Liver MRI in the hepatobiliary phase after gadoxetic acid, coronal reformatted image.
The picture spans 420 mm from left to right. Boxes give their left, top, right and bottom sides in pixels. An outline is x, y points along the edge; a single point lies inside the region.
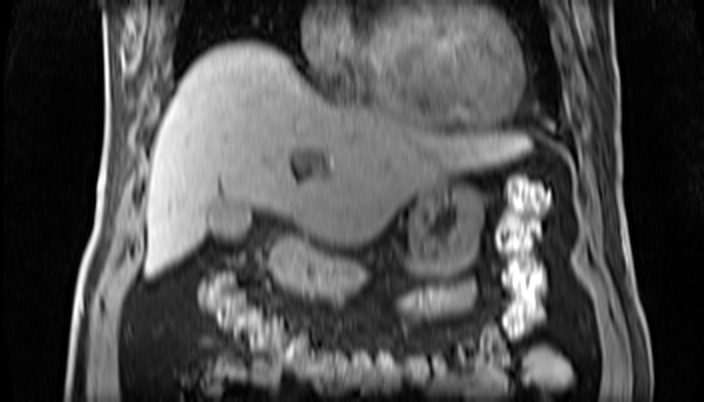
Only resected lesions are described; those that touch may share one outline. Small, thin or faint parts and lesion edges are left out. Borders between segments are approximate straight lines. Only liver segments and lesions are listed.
Segment II occupies left=320, top=111, right=531, bottom=175. Segment III is seen at left=266, top=176, right=445, bottom=240. Segment IV lies at outline (223, 45) (268, 45) (319, 104) (329, 106) (327, 149) (285, 162) (299, 186) (292, 200) (234, 200) (208, 170) (184, 159) (186, 147) (176, 137) (186, 126) (162, 124) (167, 110) (180, 109) (172, 96) (190, 66). Segment V occupies left=144, top=165, right=233, bottom=275. Segment VIII lies at outline (161, 125) (185, 126) (175, 139) (185, 147) (181, 154) (186, 165) (150, 165) (156, 131).
This slice passes through no resected lesion.